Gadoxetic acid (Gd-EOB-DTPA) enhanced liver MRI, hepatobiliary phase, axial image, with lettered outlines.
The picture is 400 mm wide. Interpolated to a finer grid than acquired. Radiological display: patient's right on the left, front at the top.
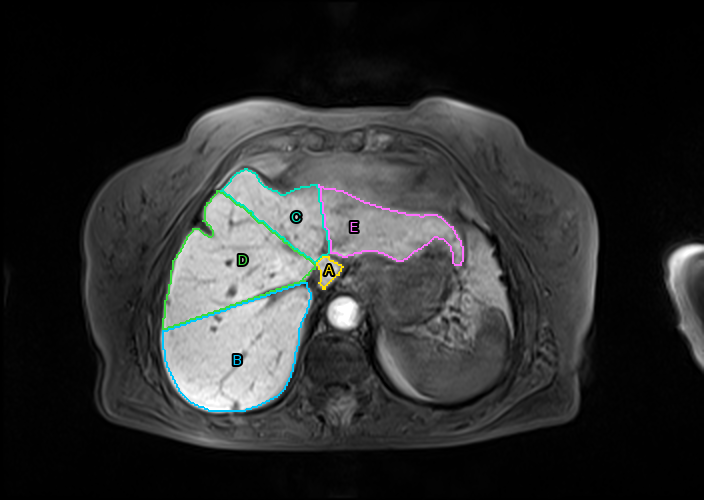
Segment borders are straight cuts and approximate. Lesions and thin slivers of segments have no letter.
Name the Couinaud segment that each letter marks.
A: S1
B: S7
C: S4
D: S8
E: S2